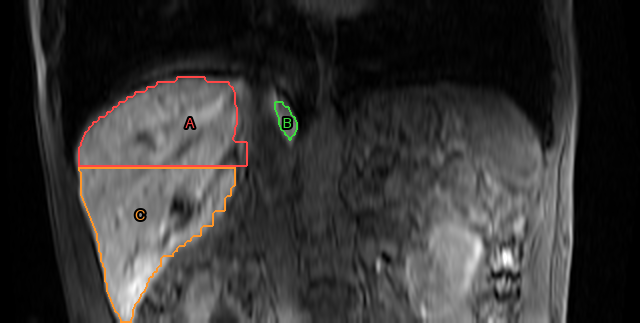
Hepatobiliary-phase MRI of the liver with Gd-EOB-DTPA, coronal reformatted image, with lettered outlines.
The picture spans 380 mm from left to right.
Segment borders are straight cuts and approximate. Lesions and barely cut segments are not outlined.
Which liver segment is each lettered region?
A: segment VII (right posterior section, superior)
B: segment I (caudate lobe)
C: segment VI (right posterior section, inferior)